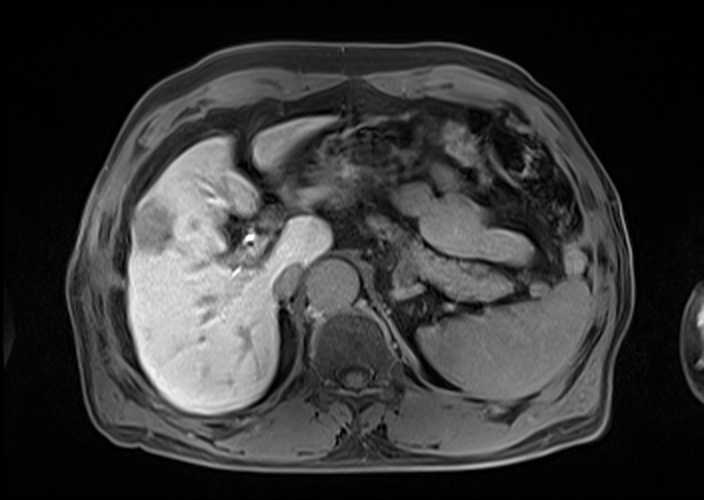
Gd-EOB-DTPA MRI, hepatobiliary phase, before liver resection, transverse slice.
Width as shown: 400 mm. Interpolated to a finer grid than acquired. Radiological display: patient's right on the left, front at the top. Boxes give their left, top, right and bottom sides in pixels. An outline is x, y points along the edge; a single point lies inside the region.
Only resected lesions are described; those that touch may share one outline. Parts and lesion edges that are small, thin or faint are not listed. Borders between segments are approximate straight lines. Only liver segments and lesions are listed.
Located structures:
- Segment I (caudate lobe): outline (298, 216) (321, 220) (331, 232) (331, 243) (313, 261) (305, 265) (294, 263) (274, 273) (268, 267) (268, 258) (278, 245) (286, 224)
- Segment III (left lateral section, inferior): outline (310, 116) (327, 116) (331, 118) (331, 121) (323, 127) (314, 129) (300, 137) (277, 160) (275, 165) (271, 167) (258, 165) (258, 162) (254, 159) (254, 140) (260, 132) (290, 120) (309, 118)
- Segment IV (left medial section): outline (218, 136) (233, 136) (231, 169) (259, 192) (259, 207) (251, 217) (238, 215) (236, 206) (209, 181) (201, 182) (201, 201) (198, 201) (164, 177) (170, 164) (186, 150)
- Segment V (right anterior section, inferior): outline (162, 176) (201, 202) (213, 225) (223, 234) (227, 251) (217, 254) (217, 263) (230, 270) (259, 270) (267, 264) (277, 274) (271, 291) (139, 323) (130, 321) (128, 260) (132, 253) (134, 206)
- Segment VI (right posterior section, inferior): outline (268, 292) (275, 302) (277, 357) (271, 379) (255, 399) (233, 409) (200, 413) (176, 405) (158, 389) (142, 365) (132, 324)
- Lesion: outline (148, 198) (159, 200) (175, 216) (175, 241) (171, 249) (159, 257) (146, 257) (136, 251) (132, 216); in segment V; 34 mm across on this slice; hypointense to the surrounding liver